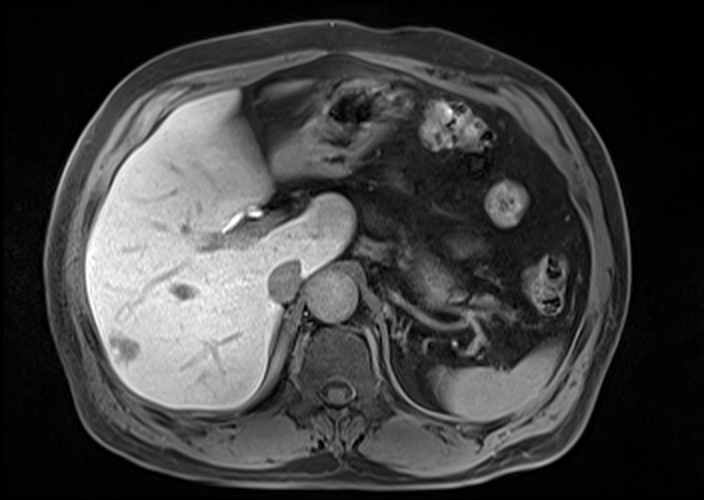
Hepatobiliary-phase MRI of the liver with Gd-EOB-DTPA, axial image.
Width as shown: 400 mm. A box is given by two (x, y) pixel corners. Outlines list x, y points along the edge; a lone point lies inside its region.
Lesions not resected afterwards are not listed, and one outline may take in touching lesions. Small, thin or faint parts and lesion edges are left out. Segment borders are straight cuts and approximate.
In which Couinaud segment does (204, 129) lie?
Segment IV.
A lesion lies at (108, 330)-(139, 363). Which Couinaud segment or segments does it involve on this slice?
Segment VI.
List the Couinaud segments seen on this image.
Segments I, IV, V and VI.